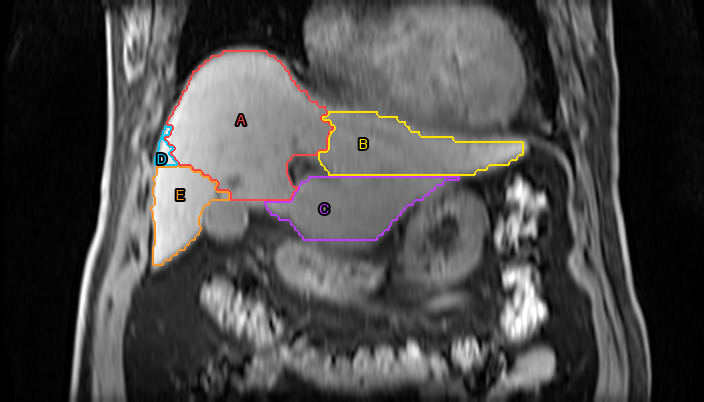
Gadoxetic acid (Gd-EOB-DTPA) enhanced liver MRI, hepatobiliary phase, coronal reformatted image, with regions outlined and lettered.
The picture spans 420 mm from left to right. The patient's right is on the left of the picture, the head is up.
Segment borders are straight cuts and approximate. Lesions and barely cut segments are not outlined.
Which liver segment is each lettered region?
A: segment IV (left medial section)
B: segment II (left lateral section, superior)
C: segment III (left lateral section, inferior)
D: segment VIII (right anterior section, superior)
E: segment V (right anterior section, inferior)